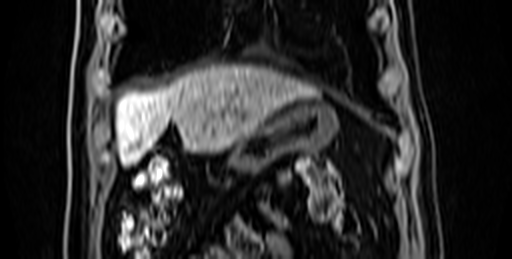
Hepatobiliary-phase MRI of the liver with Gd-EOB-DTPA, coronal reconstruction from the axial series.
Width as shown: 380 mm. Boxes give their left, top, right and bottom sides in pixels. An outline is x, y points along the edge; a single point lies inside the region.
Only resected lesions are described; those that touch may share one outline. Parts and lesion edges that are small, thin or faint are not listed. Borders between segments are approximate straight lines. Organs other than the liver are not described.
Segment II lies at (229, 86). Segment III lies at (204, 131). Segment IV is seen at (140, 117).
This slice passes through no resected lesion.